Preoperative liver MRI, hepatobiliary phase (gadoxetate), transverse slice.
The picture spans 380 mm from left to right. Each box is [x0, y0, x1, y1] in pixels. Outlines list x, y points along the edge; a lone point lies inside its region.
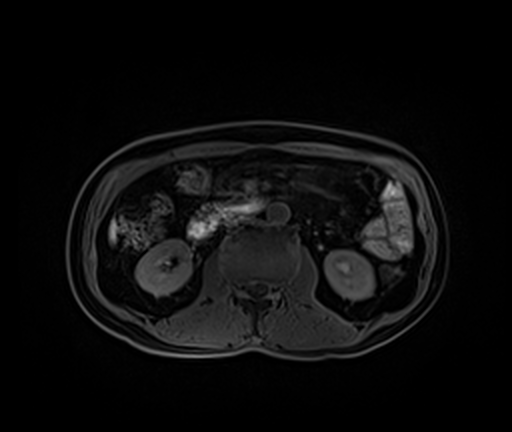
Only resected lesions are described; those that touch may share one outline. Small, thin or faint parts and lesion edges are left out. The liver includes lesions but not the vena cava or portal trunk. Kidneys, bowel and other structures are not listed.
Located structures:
- Right paraspinal musculature: [158, 296, 251, 347]
- Left paraspinal musculature: [260, 306, 357, 349]